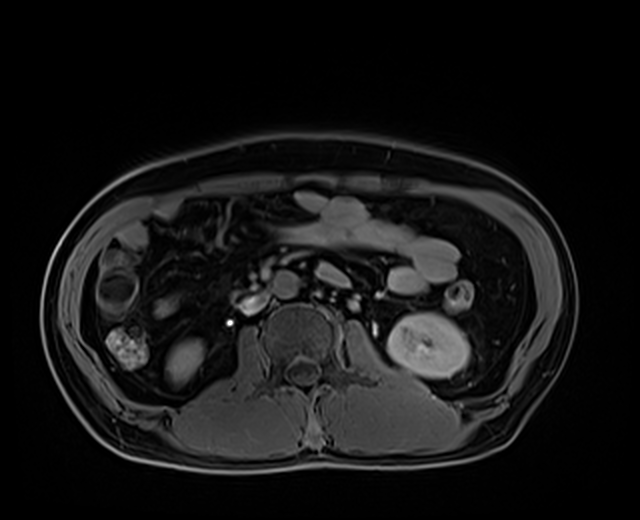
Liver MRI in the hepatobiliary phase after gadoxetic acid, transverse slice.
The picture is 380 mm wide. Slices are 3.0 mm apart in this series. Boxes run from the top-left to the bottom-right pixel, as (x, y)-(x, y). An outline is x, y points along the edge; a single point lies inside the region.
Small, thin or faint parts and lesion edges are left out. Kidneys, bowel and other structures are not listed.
On this slice:
- Right paraspinal muscle group: (174, 396)-(303, 457)
- Left paraspinal muscle group: (316, 382)-(457, 453)